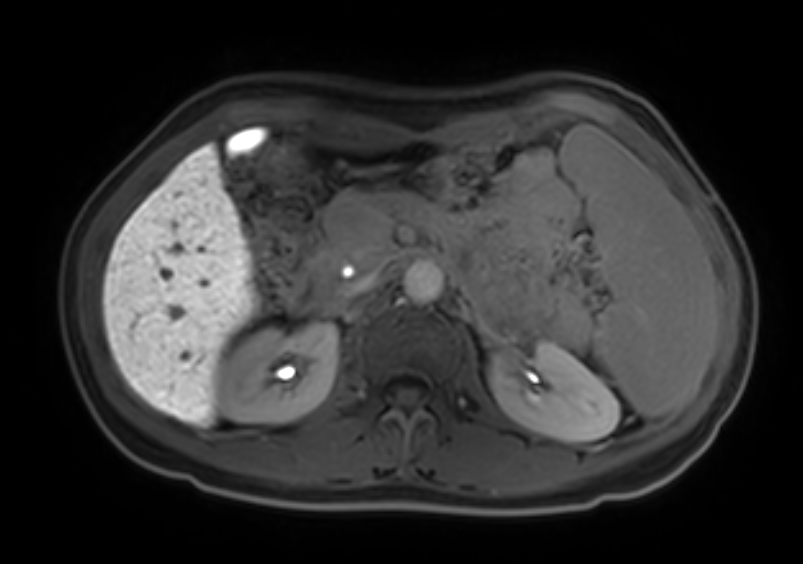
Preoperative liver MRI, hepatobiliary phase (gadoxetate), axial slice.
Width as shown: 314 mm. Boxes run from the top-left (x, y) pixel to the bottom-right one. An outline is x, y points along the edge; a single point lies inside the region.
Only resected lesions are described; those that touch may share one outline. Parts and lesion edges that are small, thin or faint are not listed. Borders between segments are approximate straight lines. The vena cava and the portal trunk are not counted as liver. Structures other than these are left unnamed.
The liver occupies outline 204,148 214,154 222,188 238,220 247,256 249,305 218,351 209,415 194,422 153,405 125,377 108,338 104,287 115,242 126,223 181,163. The spleen occupies outline 585,125 611,137 666,191 708,265 709,357 681,398 657,412 632,405 599,345 600,321 620,298 601,260 585,188 563,159 571,132. The right back muscle group (paraspinal) lies at (349, 448). The left back muscle group (paraspinal) lies at (476, 455).
No lesion that was later resected is cut by this slice.